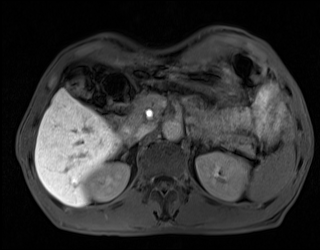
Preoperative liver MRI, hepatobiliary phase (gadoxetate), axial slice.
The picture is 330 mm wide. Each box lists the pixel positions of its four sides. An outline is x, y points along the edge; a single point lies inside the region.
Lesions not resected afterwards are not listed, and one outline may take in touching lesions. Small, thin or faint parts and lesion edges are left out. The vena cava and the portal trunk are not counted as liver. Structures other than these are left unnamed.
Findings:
- Liver: outline (62, 87) (64, 87) (77, 100) (102, 117) (113, 130) (117, 140) (114, 142) (116, 146) (113, 150) (99, 164) (91, 169) (81, 181) (81, 187) (90, 199) (90, 202) (82, 207) (69, 206) (53, 196) (39, 179) (34, 163) (35, 142) (37, 140) (42, 118) (50, 106) (51, 100)
- Spleen: outline (290, 146) (293, 148) (294, 162) (288, 177) (273, 194) (260, 200) (251, 199) (250, 195) (248, 194) (248, 187) (250, 186) (254, 172) (267, 160) (271, 159) (277, 153)
- Right back muscle group (paraspinal): (133, 213)
- Left back muscle group (paraspinal): (195, 212)